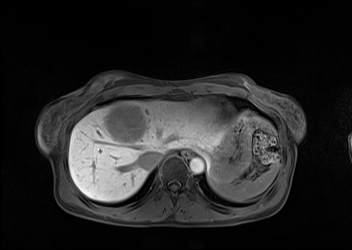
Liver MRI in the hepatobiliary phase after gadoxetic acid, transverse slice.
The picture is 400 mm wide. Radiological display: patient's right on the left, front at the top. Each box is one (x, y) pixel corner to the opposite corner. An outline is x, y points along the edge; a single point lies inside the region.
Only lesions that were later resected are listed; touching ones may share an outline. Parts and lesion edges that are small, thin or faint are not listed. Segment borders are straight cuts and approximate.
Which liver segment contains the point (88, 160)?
Segment VIII (right anterior section, superior).
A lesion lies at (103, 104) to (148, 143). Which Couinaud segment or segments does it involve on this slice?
Segment IV.
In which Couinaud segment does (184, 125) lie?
Segment II (left lateral section, superior).
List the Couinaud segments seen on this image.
Segments II, IV, VII and VIII.
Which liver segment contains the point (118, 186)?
Segment VII (right posterior section, superior).